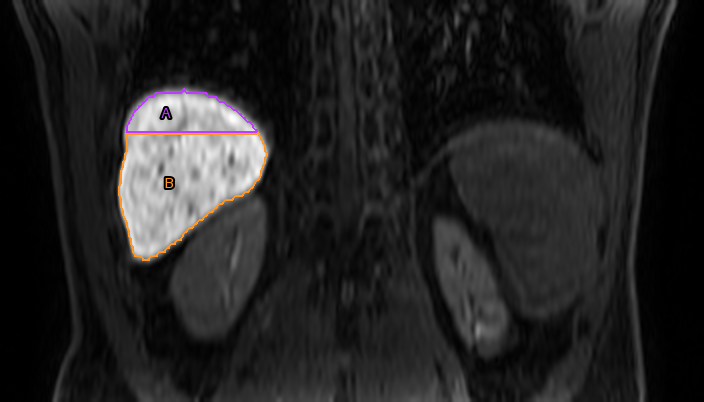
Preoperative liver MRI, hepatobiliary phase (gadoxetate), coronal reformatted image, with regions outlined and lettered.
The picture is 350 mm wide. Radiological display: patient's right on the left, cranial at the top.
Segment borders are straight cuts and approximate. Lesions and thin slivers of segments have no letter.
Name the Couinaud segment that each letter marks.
A: segment VII
B: segment VI